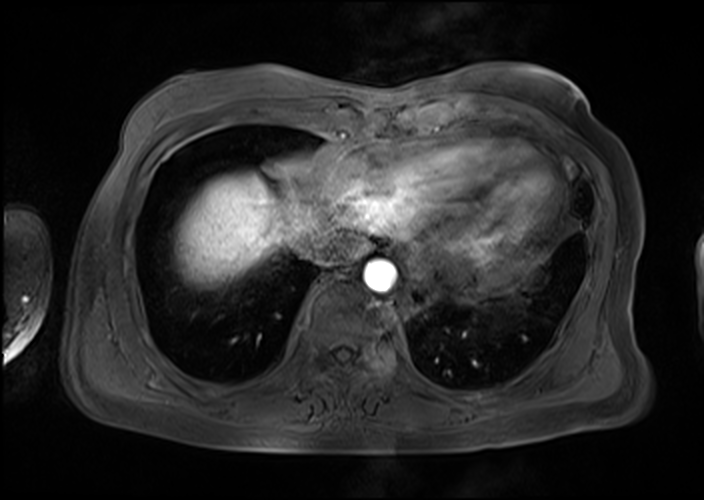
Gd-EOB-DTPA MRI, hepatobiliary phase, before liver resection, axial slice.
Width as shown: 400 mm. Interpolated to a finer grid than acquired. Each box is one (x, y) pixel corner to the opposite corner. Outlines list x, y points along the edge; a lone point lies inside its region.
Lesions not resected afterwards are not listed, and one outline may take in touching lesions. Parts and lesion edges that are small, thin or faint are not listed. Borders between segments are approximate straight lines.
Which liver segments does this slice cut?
Segments VII and VIII.
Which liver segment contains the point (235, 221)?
Segment VIII.